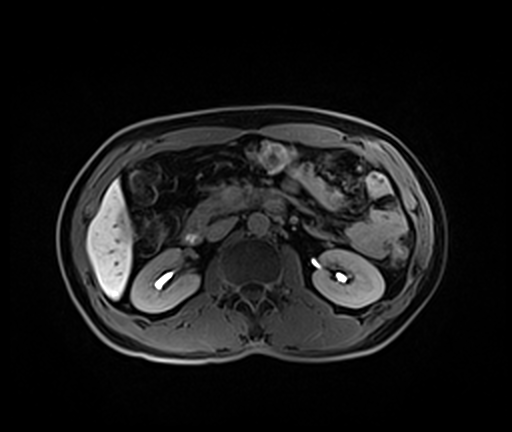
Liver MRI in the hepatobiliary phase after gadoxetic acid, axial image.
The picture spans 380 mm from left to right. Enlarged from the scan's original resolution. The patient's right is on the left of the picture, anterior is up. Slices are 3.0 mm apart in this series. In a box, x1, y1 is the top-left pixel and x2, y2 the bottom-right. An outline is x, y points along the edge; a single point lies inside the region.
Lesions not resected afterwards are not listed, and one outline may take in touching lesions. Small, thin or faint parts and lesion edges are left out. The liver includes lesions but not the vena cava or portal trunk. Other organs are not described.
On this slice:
- Liver: outline 116,178 119,178 119,191 123,194 125,209 131,220 131,263 121,293 117,297 110,297 100,285 88,253 88,228 96,217 108,188
- Right back muscle group (paraspinal): outline 208,306 217,306 220,310 225,308 230,312 235,312 247,322 247,329 243,332 239,345 233,347 174,347 173,345 160,345 146,335 148,328 177,324 180,320
- Left back muscle group (paraspinal): outline 292,302 317,306 334,316 351,316 359,322 361,329 357,335 335,345 306,347 299,343 276,343 272,341 270,334 264,331 262,318 270,310